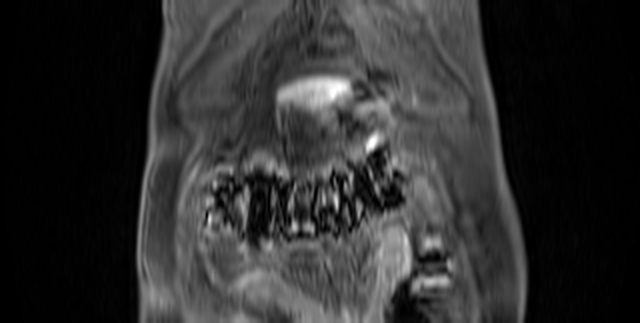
Gd-EOB-DTPA MRI, hepatobiliary phase, before liver resection, coronal reformat.
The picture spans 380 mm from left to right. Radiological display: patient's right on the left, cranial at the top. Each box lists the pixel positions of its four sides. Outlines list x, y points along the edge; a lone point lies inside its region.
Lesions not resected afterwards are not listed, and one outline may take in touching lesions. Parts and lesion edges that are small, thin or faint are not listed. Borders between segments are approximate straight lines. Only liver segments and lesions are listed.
S3 occupies outline (317, 80) (342, 81) (345, 86) (362, 86) (363, 89) (356, 95) (337, 95) (332, 110) (289, 110) (286, 105) (278, 104) (282, 99) (280, 92) (287, 86) (300, 86) (303, 81).